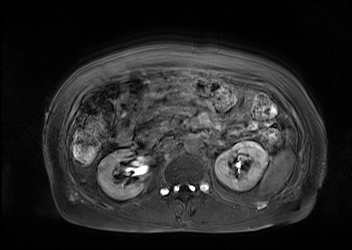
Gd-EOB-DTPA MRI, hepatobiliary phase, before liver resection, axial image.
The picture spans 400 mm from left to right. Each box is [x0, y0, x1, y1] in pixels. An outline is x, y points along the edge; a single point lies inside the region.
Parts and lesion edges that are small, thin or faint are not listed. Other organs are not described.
{"spleen": "outline 280,156 288,157 289,163 287,174 285,175 284,181 281,183 279,188 265,193 261,190 261,182 263,181 269,166", "right paraspinal muscle group (erector spinae)": "(152, 210)", "left paraspinal muscle group (erector spinae)": "(215, 212)"}